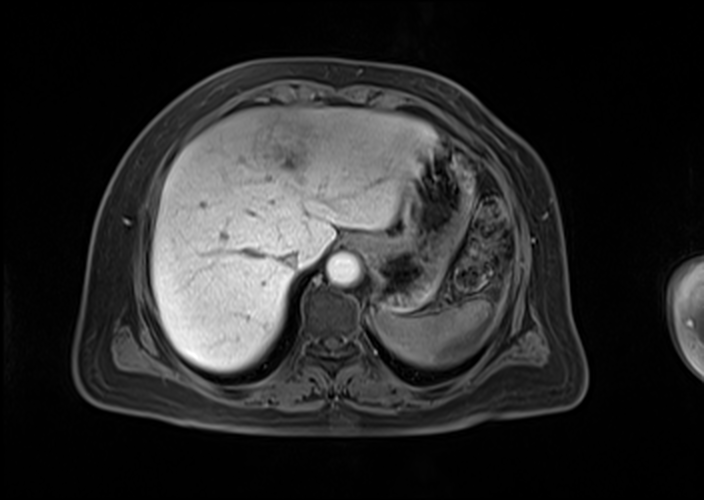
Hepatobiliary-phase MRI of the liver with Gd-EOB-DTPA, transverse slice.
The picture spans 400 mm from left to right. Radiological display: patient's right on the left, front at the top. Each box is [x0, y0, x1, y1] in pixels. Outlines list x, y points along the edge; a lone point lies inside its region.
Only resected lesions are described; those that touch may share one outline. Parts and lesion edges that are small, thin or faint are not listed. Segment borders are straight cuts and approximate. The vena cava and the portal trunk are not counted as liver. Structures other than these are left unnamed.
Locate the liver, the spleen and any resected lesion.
The liver occupies [150, 106, 435, 373]. The spleen occupies outline 470,302 481,302 487,310 479,325 425,359 410,357 394,347 376,323 378,314 400,318 439,316 447,314 448,310 469,306. The hepatic lesion lies at [254, 110, 311, 175], in segment IV with extension into segment II, longest diameter 38 mm here.